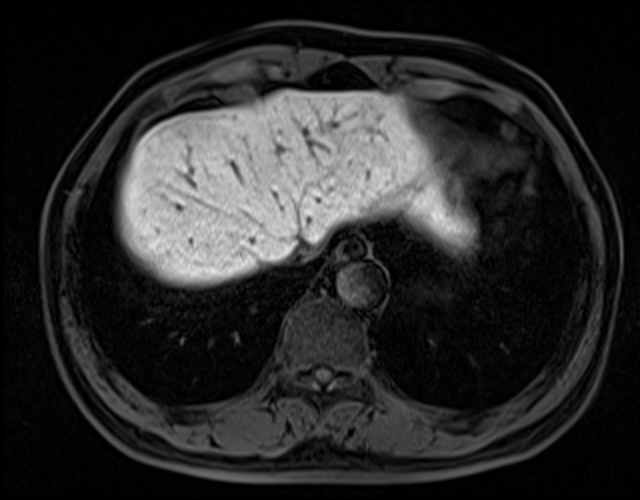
Liver MRI in the hepatobiliary phase after gadoxetic acid, axial image.
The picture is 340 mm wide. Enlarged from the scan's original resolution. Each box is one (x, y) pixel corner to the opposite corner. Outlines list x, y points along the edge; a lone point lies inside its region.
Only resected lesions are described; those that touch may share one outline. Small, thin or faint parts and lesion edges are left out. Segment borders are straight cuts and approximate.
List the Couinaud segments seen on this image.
Segments 2, 4, 7 and 8.
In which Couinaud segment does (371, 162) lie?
Segment 2.
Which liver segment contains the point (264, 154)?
Segment 4.